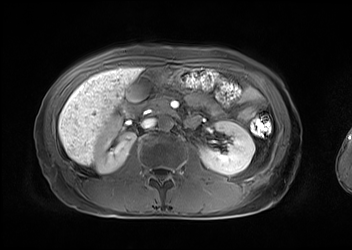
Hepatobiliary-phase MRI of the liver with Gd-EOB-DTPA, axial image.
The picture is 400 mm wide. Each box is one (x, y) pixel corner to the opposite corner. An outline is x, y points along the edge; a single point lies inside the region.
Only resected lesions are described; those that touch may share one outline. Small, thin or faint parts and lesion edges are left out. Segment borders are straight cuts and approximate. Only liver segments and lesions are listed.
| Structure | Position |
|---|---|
| segment 5 | (68, 67) to (145, 108) |
| segment 6 | (58, 101) to (111, 166) |